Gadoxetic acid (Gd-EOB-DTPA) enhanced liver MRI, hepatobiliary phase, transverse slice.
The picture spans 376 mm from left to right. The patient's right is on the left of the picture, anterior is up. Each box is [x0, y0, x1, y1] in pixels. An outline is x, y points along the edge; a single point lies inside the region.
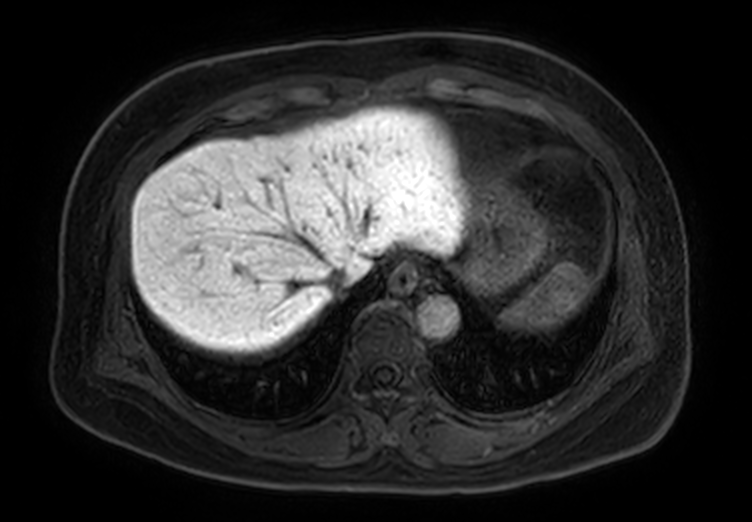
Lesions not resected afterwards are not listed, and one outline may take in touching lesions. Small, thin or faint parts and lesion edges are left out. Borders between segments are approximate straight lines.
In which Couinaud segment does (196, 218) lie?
S8.
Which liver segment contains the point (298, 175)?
S4.
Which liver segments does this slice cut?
S1, S2, S4, S7 and S8.
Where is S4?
Outline 320,122 333,122 353,242 353,249 342,253 331,267 208,143 279,136.